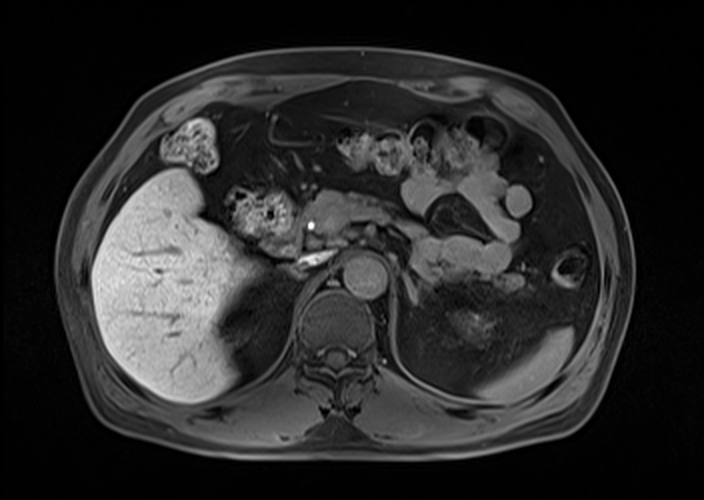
Hepatobiliary-phase MRI of the liver with Gd-EOB-DTPA, transverse slice.
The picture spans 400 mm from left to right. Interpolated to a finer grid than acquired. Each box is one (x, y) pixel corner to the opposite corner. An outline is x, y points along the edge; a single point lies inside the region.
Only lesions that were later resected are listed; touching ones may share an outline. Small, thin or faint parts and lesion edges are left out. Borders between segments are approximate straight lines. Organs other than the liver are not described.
Segment V lies at (157, 241). Segment VI lies at (164, 338).
This slice passes through no resected lesion.